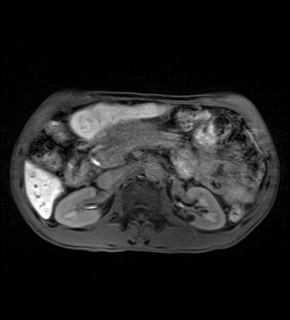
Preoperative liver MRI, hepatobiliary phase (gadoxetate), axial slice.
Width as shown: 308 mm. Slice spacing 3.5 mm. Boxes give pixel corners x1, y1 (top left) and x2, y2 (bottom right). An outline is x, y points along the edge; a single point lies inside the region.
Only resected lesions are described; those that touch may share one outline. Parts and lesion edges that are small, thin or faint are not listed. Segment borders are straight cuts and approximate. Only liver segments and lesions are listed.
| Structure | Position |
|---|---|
| segment 3 | outline 99,104 127,107 154,104 162,107 164,110 154,116 118,120 108,124 91,137 78,134 71,127 71,118 74,114 |
| segment 5 | x1=25 y1=163 x2=59 y2=190 |
| segment 6 | x1=27 y1=187 x2=60 y2=217 |
No lesion that was later resected is cut by this slice.